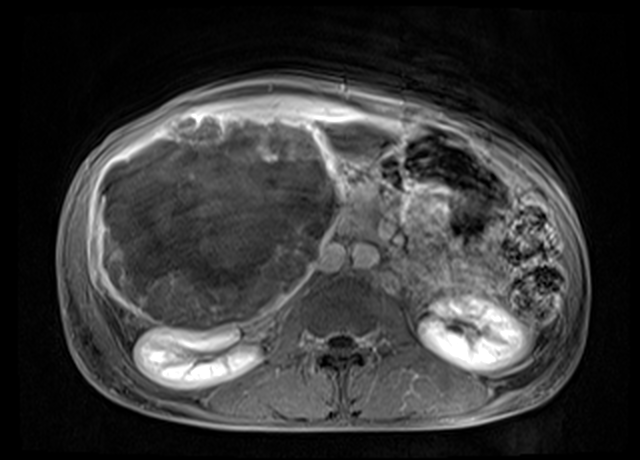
Liver MRI in the hepatobiliary phase after gadoxetic acid, transverse slice.
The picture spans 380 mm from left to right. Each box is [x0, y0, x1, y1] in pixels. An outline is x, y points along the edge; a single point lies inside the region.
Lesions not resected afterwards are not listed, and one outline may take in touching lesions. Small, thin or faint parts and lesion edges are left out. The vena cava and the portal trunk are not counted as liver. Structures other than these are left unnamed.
The liver lies at [86, 94, 417, 335]. The right paraspinal muscle group (erector spinae) lies at (298, 394). Left paraspinal muscle group (erector spinae): [350, 368, 483, 419]. The lesion is seen at [94, 112, 345, 333], longest diameter 152 mm here, darker than the surrounding parenchyma.